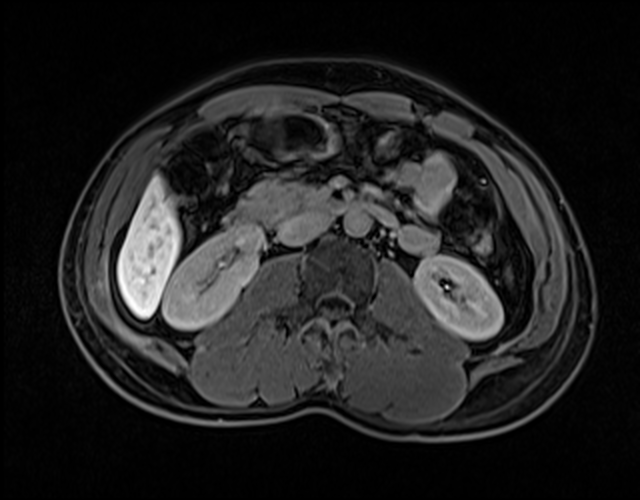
Liver MRI in the hepatobiliary phase after gadoxetic acid, axial slice.
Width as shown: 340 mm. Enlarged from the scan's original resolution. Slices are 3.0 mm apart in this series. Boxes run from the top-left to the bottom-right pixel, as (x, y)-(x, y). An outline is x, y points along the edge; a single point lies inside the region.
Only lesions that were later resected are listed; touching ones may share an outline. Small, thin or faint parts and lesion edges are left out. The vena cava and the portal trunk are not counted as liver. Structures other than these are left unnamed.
The liver lies at outline (154, 178) (159, 180) (175, 220) (177, 253) (155, 309) (144, 317) (128, 305) (122, 293) (118, 260) (132, 218). The right back muscle group (paraspinal) occupies outline (260, 336) (277, 336) (280, 342) (313, 342) (317, 383) (281, 403) (266, 403) (261, 395) (249, 403) (222, 403) (198, 389) (190, 377) (190, 364) (200, 346) (209, 350) (226, 344) (253, 342). Left back muscle group (paraspinal): outline (378, 338) (396, 352) (435, 354) (461, 366) (465, 376) (465, 395) (461, 401) (445, 415) (429, 421) (394, 421) (379, 411) (350, 405) (350, 396) (344, 395) (344, 344) (371, 346).